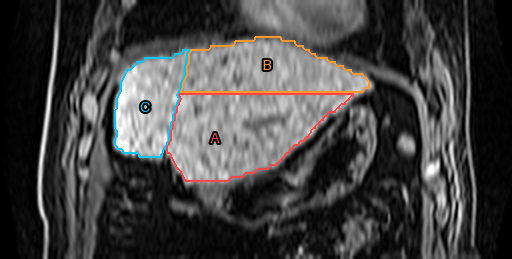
Hepatobiliary-phase MRI of the liver with Gd-EOB-DTPA, coronal reformat, with regions outlined and lettered.
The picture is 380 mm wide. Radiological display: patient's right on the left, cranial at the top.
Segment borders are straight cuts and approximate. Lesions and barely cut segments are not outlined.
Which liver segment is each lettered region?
A: segment 3
B: segment 2
C: segment 4